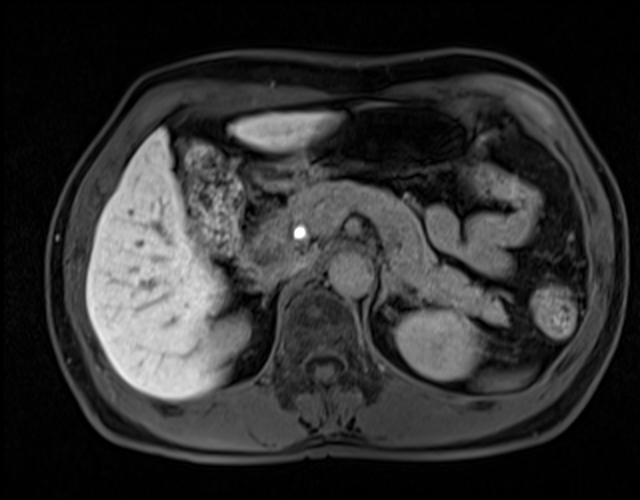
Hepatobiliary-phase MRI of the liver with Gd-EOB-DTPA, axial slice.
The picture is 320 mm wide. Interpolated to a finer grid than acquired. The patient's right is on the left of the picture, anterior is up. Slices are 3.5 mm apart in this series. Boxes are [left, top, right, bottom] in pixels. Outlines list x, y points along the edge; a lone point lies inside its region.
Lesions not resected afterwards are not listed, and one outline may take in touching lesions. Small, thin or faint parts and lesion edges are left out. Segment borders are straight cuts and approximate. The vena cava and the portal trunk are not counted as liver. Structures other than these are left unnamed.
The liver is seen at outline 158,126 163,126 171,136 171,165 177,172 189,239 221,270 227,284 225,297 209,320 211,329 205,338 207,365 210,370 221,372 223,379 213,391 183,401 154,399 130,387 106,359 86,309 94,228 132,154 and outline 274,110 343,110 345,121 337,131 293,149 262,149 228,133 228,126 238,118. The spleen occupies outline 488,374 503,374 504,376 506,374 519,374 523,378 523,381 513,389 508,389 507,391 494,391 493,389 486,389 482,385 484,378. The right back muscle group (paraspinal) occupies outline 304,394 321,402 325,425 314,429 305,417 300,417 297,423 303,428 305,439 287,447 238,449 192,441 166,429 170,416 213,412 268,398 277,398 284,412 293,412 294,400. The left back muscle group (paraspinal) lies at outline 390,382 438,406 466,412 505,408 507,417 489,431 433,443 378,441 364,435 355,421 348,421 344,427 334,413 334,402 342,392 361,390 365,405 371,408 380,401.